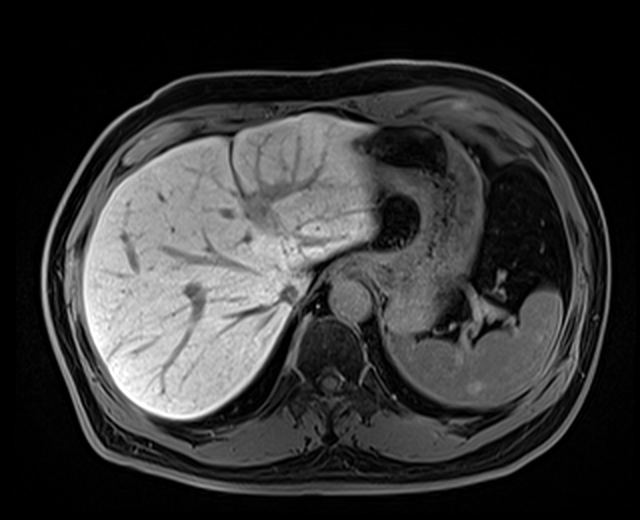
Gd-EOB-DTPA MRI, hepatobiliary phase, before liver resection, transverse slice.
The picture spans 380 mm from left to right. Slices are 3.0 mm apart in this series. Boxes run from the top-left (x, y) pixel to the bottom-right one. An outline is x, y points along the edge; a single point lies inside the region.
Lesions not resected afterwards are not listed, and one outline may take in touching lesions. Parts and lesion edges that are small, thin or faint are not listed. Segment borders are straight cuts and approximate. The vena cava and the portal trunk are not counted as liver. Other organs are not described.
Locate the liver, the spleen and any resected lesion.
The liver lies at (84, 114) to (373, 419). The spleen lies at outline 542,290 561,296 555,339 537,371 491,403 452,403 424,391 388,353 382,337 389,332 398,340 416,344 445,342 460,354 471,354 482,336 513,332 520,325 524,302.